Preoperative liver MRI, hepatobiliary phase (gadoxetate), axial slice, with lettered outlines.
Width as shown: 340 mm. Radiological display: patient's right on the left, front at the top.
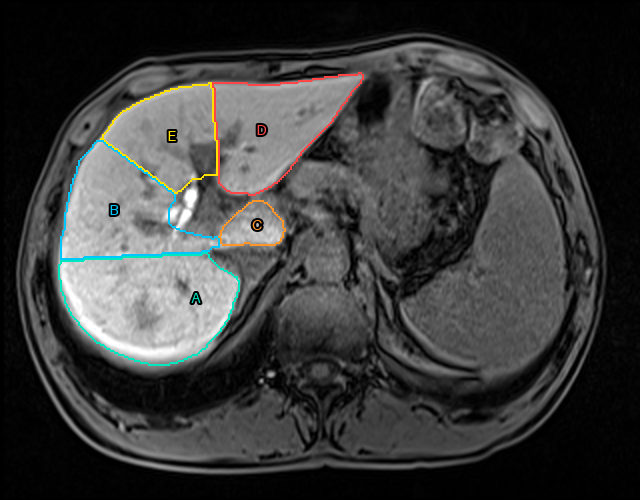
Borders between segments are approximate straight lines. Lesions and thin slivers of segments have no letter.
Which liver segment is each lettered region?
A: segment VII
B: segment VIII
C: segment I
D: segment III
E: segment IV